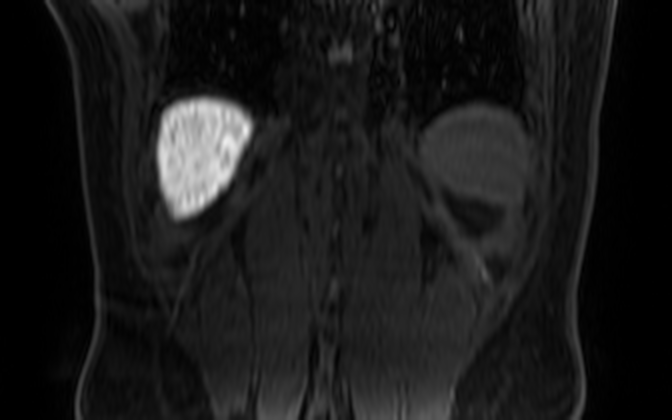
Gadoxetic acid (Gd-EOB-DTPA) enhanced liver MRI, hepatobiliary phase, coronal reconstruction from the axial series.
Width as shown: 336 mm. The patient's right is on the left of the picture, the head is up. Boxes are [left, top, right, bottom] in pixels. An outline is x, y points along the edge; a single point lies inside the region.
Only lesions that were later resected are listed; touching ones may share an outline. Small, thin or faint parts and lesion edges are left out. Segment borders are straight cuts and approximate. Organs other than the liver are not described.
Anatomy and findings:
- Segment VI: [160, 148, 239, 215]
- Segment VII: [162, 100, 249, 147]